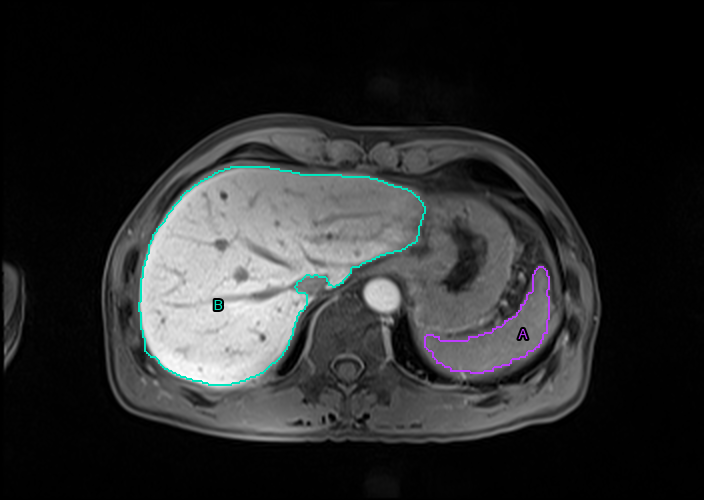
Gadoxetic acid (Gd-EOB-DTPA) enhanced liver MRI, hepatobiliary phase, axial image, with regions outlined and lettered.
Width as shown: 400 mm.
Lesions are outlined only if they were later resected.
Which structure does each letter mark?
A: spleen
B: liver